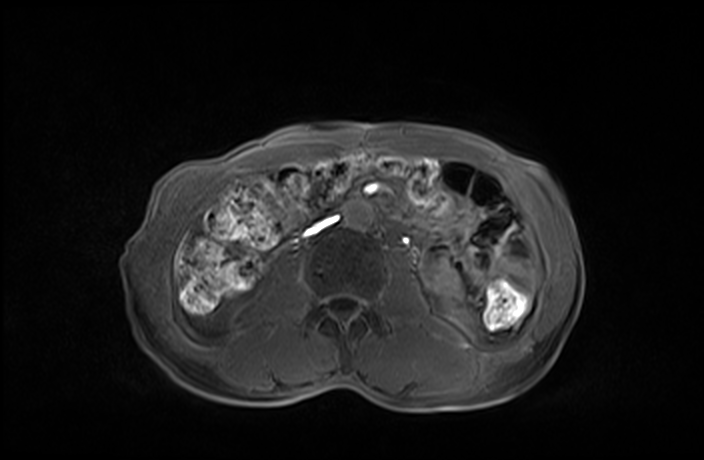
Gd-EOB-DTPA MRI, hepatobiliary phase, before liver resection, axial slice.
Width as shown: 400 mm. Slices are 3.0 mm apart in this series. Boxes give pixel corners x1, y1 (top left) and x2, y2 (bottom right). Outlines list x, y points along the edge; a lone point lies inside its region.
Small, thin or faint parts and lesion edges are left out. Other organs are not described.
The right back muscle group (paraspinal) lies at (294, 360). The left back muscle group (paraspinal) is seen at x1=358 y1=328 x2=473 y2=391.